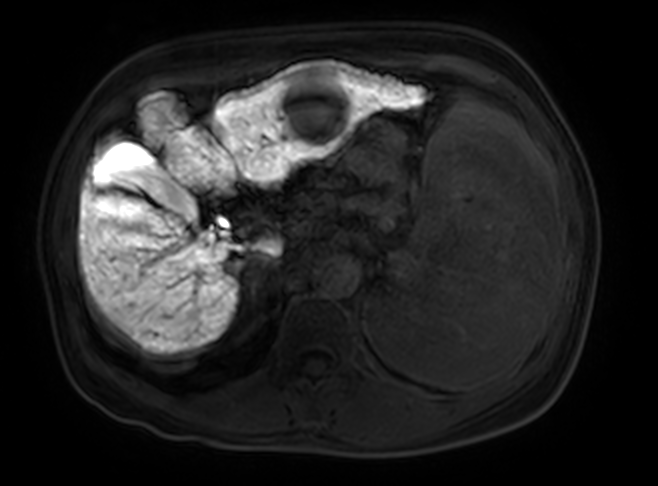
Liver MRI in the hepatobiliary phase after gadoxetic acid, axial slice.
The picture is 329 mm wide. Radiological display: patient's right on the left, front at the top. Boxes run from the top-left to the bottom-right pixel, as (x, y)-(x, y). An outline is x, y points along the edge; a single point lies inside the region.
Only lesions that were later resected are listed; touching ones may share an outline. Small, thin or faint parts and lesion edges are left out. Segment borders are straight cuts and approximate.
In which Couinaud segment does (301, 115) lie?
Segment III.
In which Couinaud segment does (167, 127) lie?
Segment IV.
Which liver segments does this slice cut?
Segments I, III, IV, V and VI.
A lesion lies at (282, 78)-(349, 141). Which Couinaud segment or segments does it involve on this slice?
Segment III.
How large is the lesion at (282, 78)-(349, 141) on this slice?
About 35 mm.
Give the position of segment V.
Outline (100, 190) (129, 192) (155, 204) (156, 210) (169, 210) (180, 222) (202, 236) (209, 236) (216, 244) (243, 244) (249, 251) (230, 251) (229, 255) (209, 259) (84, 279) (80, 267) (80, 204) (84, 192).
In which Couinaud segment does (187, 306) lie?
Segment VI.
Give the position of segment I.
Outline (266, 236) (277, 236) (281, 244) (281, 251) (277, 255) (260, 255) (259, 253) (252, 253) (250, 248) (253, 248) (256, 242) (263, 240).